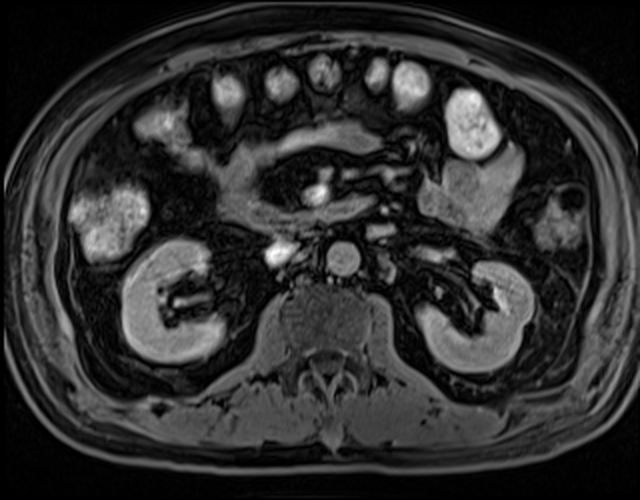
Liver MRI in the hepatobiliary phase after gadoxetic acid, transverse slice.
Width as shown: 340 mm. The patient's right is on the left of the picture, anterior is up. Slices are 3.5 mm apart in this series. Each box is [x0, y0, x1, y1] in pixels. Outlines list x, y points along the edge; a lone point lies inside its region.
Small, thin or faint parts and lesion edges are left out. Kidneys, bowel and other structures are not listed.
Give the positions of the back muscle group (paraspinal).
The right back muscle group (paraspinal) lies at [158, 384, 319, 445]. Left back muscle group (paraspinal): [338, 382, 503, 445].